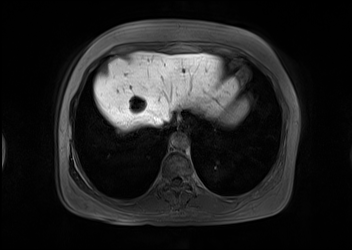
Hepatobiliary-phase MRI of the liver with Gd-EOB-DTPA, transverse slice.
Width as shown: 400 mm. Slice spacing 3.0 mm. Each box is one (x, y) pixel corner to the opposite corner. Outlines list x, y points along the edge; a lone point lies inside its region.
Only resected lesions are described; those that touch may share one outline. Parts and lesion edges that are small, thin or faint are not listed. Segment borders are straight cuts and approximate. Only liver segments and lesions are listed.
Couinaud segment II is seen at outline 191,54 208,54 218,59 220,72 216,88 231,79 235,80 236,90 228,104 231,106 244,100 246,102 245,110 237,120 219,118 193,104 172,110 173,55. Couinaud segment IV occupies outline 137,53 172,55 171,111 165,119 157,109 131,63 134,61 135,54. Couinaud segment VIII is seen at outline 117,59 130,62 156,109 164,120 160,123 154,124 144,122 129,128 119,128 102,115 95,101 95,81 107,66.
This slice passes through no resected lesion.